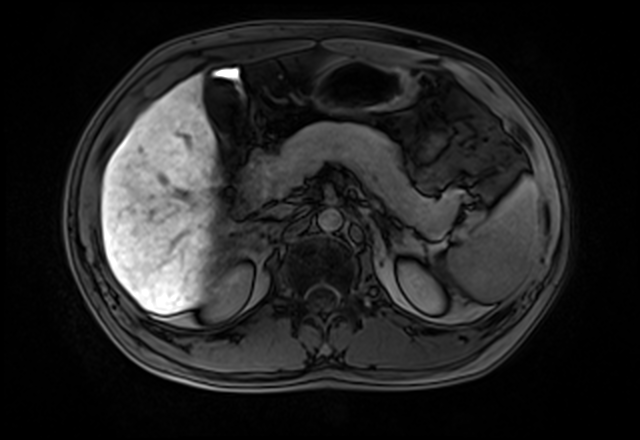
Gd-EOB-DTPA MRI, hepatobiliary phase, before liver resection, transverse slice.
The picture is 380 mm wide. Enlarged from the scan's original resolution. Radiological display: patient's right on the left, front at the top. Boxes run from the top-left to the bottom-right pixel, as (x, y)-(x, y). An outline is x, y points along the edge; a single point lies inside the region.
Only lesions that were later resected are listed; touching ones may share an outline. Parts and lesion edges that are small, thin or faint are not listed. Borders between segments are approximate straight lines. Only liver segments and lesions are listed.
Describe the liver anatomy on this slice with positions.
Segment V (right anterior section, inferior): outline (192, 76) (201, 78) (201, 109) (215, 138) (209, 191) (182, 189) (155, 181) (104, 177) (110, 158) (134, 122) (154, 102). Segment VI (right posterior section, inferior): outline (104, 178) (155, 182) (209, 194) (209, 241) (199, 278) (199, 297) (193, 305) (171, 313) (158, 313) (140, 305) (118, 281) (106, 257) (102, 233).
No resected lesion lies on this slice.